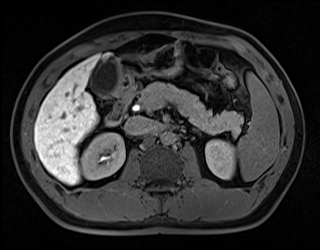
Gadoxetic acid (Gd-EOB-DTPA) enhanced liver MRI, hepatobiliary phase, transverse slice.
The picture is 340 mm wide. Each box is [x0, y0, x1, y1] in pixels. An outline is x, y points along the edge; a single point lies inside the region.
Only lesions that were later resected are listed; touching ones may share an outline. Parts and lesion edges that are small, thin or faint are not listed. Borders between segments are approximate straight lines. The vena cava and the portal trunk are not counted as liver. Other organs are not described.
{"liver": "outline 96,55 98,56 98,58 89,73 84,90 92,98 96,117 89,130 74,146 78,179 74,183 68,183 59,179 49,171 41,160 35,144 35,124 44,100 59,80 72,68", "spleen": "outline 248,73 252,73 266,90 277,121 276,154 266,169 250,179 244,178 240,165 240,144 250,130 253,119 253,105 247,83", "right paraspinal muscle group": "outline 134,190 138,192 141,198 146,196 155,200 156,210 153,214 142,219 134,220 109,219 81,214 73,206 74,198 81,194 100,194 104,192 125,193", "left paraspinal muscle group": "outline 187,189 192,191 238,189 251,196 253,204 244,213 232,217 205,219 198,217 183,220 169,216 165,209 165,204 169,199 177,197"}